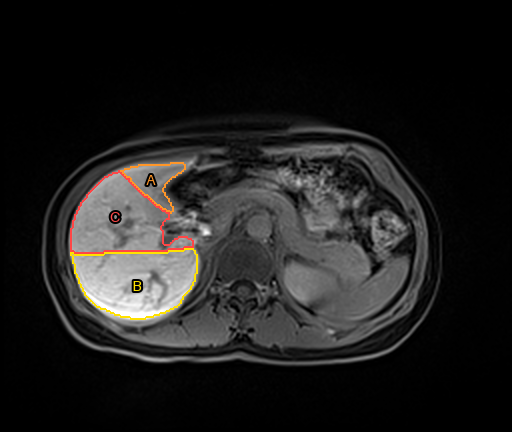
Gadoxetic acid (Gd-EOB-DTPA) enhanced liver MRI, hepatobiliary phase, axial slice, with regions outlined and lettered.
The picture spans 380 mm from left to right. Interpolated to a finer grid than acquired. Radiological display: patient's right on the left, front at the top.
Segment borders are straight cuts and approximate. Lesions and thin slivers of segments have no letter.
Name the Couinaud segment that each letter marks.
A: segment IV
B: segment VI
C: segment V